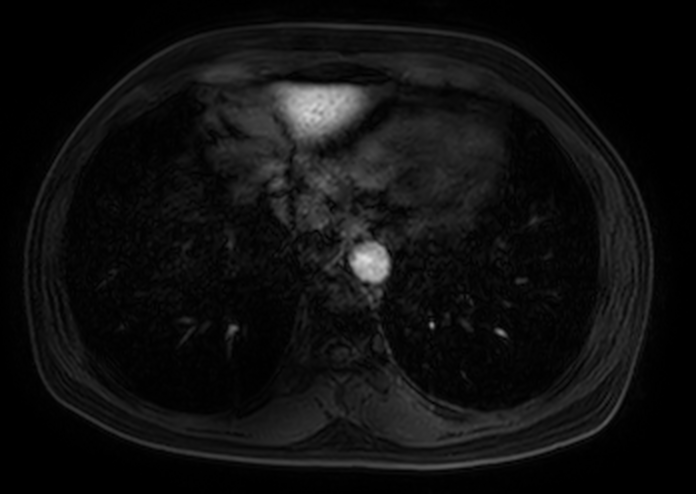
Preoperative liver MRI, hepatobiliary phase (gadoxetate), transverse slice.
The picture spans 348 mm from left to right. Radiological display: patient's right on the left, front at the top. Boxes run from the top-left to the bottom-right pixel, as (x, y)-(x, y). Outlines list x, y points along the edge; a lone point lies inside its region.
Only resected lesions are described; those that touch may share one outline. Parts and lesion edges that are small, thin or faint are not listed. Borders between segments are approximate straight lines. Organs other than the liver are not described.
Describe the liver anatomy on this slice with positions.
Segment II (left lateral section, superior) lies at (315, 112).
No resected lesion lies on this slice.